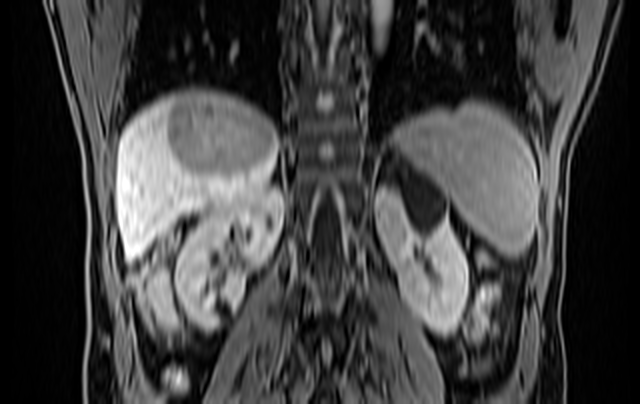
Hepatobiliary-phase MRI of the liver with Gd-EOB-DTPA, coronal reformat.
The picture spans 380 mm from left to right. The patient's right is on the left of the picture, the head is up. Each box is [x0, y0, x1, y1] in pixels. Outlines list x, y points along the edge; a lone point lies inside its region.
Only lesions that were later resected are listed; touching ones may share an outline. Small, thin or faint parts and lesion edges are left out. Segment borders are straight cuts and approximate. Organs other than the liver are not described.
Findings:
- Segment VI (right posterior section, inferior): outline 116,172 273,172 273,175 267,190 258,196 223,201 220,206 203,206 200,211 185,211 170,231 157,233 143,256 136,257 131,263 129,272 130,263 124,256 118,213 114,210
- Segment VII (right posterior section, superior): [116, 91, 279, 171]
- Liver lesion: [166, 91, 275, 181]; lying in segment VII; 71 mm across on this slice; darker than the surrounding parenchyma